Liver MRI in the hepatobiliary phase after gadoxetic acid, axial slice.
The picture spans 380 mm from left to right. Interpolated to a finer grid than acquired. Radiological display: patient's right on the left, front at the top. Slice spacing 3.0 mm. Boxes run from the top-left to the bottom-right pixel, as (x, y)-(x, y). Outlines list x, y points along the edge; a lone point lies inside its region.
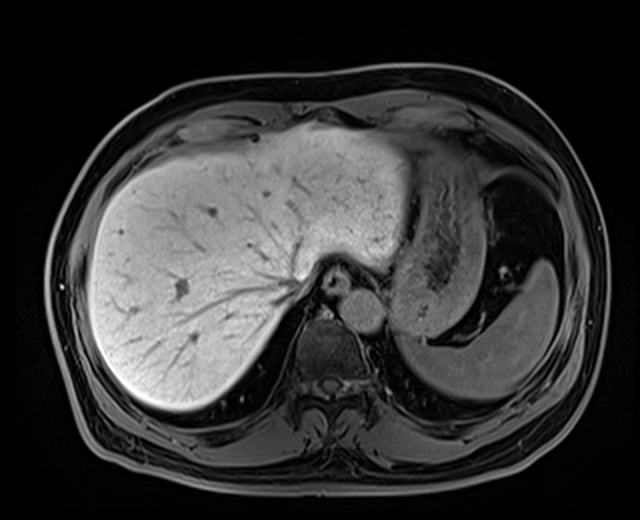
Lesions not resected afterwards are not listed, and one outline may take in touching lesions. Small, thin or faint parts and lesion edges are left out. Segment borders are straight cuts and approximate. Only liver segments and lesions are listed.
Segment II: outline (302, 124) (377, 132) (399, 156) (405, 184) (403, 217) (395, 247) (379, 265) (366, 263) (345, 251) (330, 251) (313, 262) (305, 277) (296, 277) (266, 136). Segment IV occupies outline (262, 138) (267, 142) (295, 277) (288, 277) (285, 281) (268, 277) (112, 201) (136, 176) (168, 160) (200, 152) (231, 150) (248, 142) (259, 142). Segment VII occupies outline (274, 302) (283, 309) (261, 349) (227, 389) (199, 407) (166, 409) (136, 397) (116, 377) (100, 351). Segment VIII is seen at outline (110, 202) (222, 258) (281, 282) (283, 293) (273, 303) (100, 349) (90, 319) (88, 282) (96, 236).